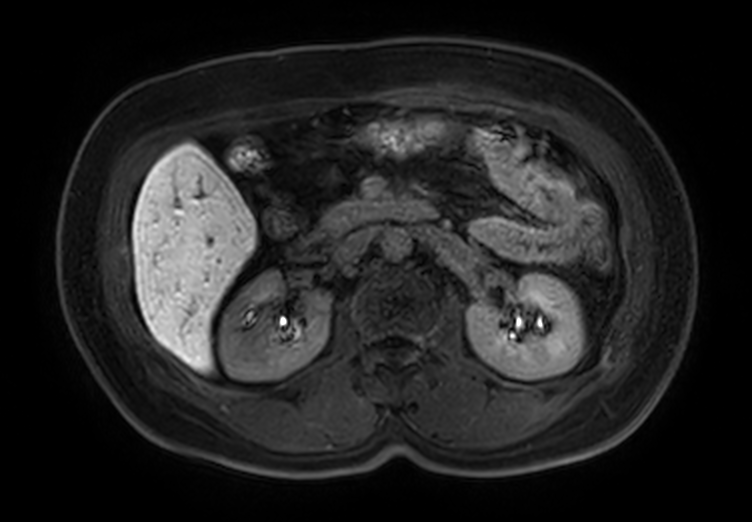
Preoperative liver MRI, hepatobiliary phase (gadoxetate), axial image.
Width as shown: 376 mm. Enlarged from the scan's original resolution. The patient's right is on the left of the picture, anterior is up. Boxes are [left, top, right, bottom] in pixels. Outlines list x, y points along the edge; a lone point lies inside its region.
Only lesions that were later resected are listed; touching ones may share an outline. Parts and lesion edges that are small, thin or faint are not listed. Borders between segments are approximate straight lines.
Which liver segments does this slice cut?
Segments V and VI.
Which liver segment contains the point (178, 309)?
Segment VI.
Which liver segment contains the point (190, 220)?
Segment V.
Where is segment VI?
Outline 136,276 231,278 209,318 209,369 192,367 158,341 142,313.